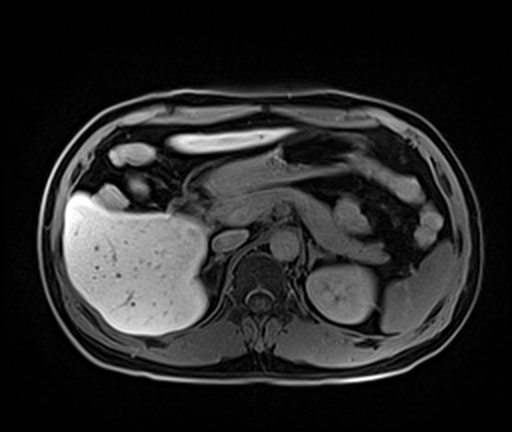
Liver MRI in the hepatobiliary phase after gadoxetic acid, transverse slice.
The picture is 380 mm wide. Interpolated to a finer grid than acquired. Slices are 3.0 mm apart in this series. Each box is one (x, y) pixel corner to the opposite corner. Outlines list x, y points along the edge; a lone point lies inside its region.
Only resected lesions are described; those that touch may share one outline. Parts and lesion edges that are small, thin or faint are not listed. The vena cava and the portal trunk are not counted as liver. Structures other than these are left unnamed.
The liver lies at outline 78,194 93,198 108,212 114,214 157,214 185,220 201,228 205,235 199,258 199,277 209,300 205,311 189,323 166,329 161,333 132,333 116,327 90,298 78,289 68,267 64,253 64,224 68,204 and outline 262,126 291,126 303,131 297,135 286,135 273,145 223,155 188,155 162,143 168,134 198,130 243,130. The spleen occupies outline 442,244 449,244 451,249 449,277 441,295 415,323 401,331 384,331 382,312 386,311 388,292 394,284 413,276.
No lesion that was later resected is cut by this slice.